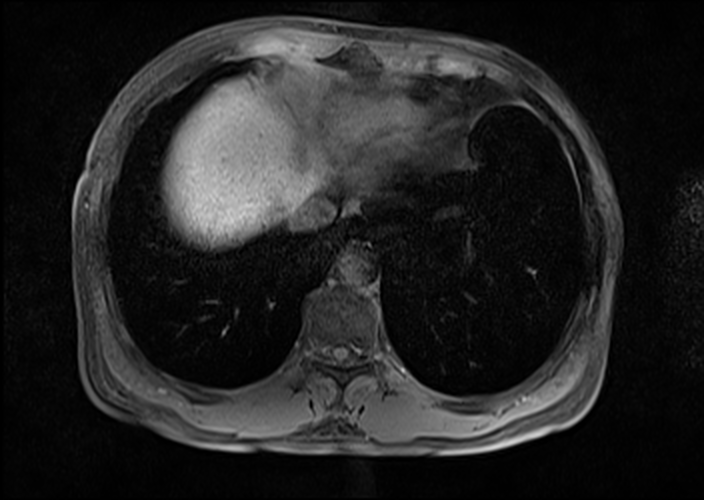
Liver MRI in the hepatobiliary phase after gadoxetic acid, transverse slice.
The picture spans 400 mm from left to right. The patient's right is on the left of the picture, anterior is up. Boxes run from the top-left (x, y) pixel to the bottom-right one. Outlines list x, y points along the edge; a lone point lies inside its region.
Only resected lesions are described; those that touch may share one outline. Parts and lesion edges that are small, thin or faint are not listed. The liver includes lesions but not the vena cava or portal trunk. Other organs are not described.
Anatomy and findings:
- Liver: (168, 80) to (331, 243)
This slice passes through no resected lesion.